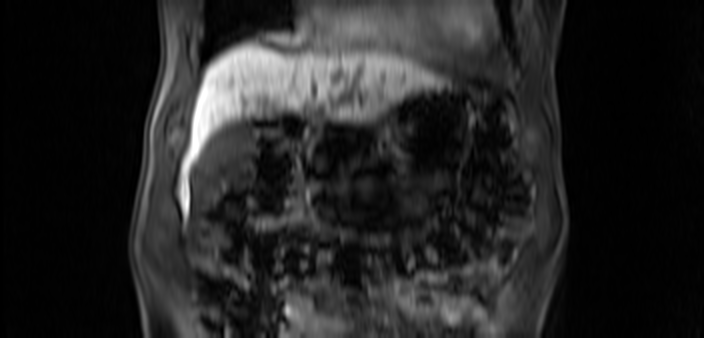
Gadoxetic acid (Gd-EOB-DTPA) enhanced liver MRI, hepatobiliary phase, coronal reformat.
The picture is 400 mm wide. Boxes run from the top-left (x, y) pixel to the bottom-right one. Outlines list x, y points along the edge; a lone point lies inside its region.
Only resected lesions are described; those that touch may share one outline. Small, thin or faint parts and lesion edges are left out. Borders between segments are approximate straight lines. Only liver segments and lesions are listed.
On this slice:
- Segment II: outline 336,48 339,53 376,53 379,58 402,58 405,63 416,63 419,69 424,69 435,79 444,79 445,83 439,83 436,89 328,89 327,84 318,83 318,75 330,67
- Segment III: outline 328,90 413,90 413,93 405,94 402,99 391,99 388,105 373,110 370,115 335,115 326,99 314,104
- Segment IV: outline 272,48 279,53 335,48 329,67 317,75 327,93 312,105 281,105 257,110 253,120 231,120 211,133 206,147 197,147 190,141 194,111 256,79
- Segment V: outline 189,142 195,143 195,146 201,148 201,151 197,154 197,162 193,163 189,170 189,220 185,221 180,209 182,202 178,199 180,194 178,175
- Segment VIII: outline 243,37 267,38 265,46 271,48 271,56 265,59 261,72 256,78 249,78 247,83 241,83 238,89 231,89 222,99 211,99 208,105 194,110 208,64 231,42 240,42